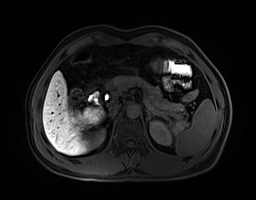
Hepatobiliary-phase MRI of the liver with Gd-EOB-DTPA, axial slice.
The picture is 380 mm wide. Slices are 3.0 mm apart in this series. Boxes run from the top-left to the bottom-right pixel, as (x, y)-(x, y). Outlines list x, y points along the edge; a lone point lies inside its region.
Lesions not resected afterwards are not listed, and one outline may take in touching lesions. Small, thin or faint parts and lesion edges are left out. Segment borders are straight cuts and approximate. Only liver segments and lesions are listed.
Couinaud segment V occupies outline (57, 71) (59, 71) (61, 73) (65, 83) (66, 107) (71, 114) (70, 116) (43, 115) (43, 108) (47, 91) (51, 79) and outline (86, 109) (93, 109) (94, 110) (96, 110) (98, 112) (98, 113) (97, 114) (97, 115) (93, 115) (92, 116) (88, 116) (87, 117) (82, 117) (81, 116) (86, 110). Couinaud segment VI lies at outline (43, 116) (67, 116) (71, 117) (73, 119) (79, 120) (83, 118) (98, 116) (98, 119) (96, 122) (80, 123) (80, 138) (85, 143) (86, 149) (85, 151) (78, 154) (68, 154) (58, 150) (48, 138) (44, 128).